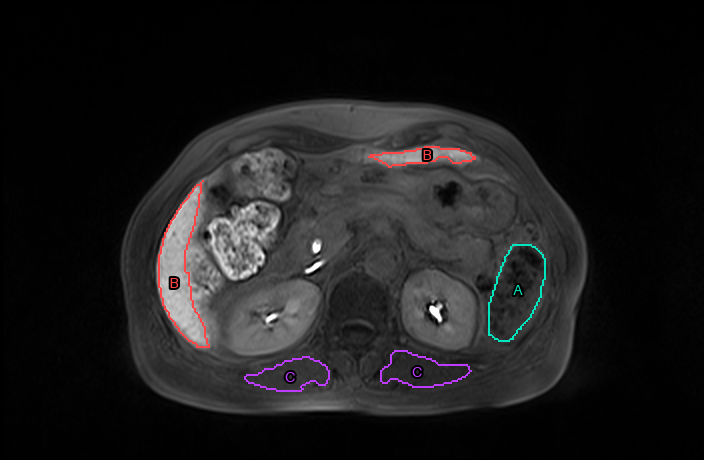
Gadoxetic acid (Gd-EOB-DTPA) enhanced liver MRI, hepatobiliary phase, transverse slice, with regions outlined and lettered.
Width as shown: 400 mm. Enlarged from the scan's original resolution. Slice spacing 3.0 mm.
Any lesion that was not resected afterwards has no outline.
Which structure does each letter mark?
A: spleen
B: liver
C: paraspinal musculature